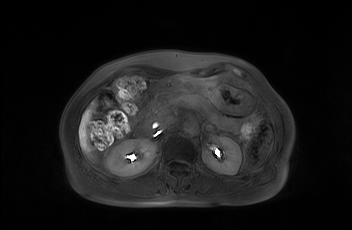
Preoperative liver MRI, hepatobiliary phase (gadoxetate), transverse slice.
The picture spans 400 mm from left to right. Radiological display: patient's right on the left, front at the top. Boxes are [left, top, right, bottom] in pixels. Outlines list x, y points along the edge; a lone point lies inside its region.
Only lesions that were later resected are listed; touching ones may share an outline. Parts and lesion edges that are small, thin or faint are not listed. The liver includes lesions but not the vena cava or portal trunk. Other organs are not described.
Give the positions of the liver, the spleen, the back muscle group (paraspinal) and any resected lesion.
Liver: outline 87,109 88,109 88,115 87,116 87,120 85,126 85,141 88,148 87,152 83,150 83,149 81,147 81,144 79,142 79,125 81,119. The spleen lies at outline 263,121 266,123 270,130 268,149 263,161 257,166 252,166 248,161 248,144 255,128. The right back muscle group (paraspinal) lies at (144, 187). Left back muscle group (paraspinal): (203, 183).
No lesion that was later resected is cut by this slice.